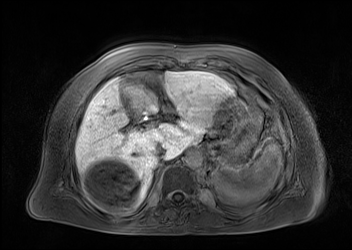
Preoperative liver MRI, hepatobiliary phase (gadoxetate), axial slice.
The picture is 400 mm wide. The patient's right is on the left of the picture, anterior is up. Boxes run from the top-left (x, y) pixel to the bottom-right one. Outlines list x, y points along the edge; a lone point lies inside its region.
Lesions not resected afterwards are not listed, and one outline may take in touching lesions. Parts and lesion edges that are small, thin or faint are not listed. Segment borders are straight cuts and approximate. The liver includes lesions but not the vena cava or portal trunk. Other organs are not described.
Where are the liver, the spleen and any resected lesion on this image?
The liver is seen at (76, 70) to (235, 212). The spleen lies at outline 269,144 276,145 279,157 277,158 274,178 267,189 255,193 240,193 225,189 217,183 216,177 223,170 240,174 254,165. The liver lesion lies at (83, 158) to (140, 212), in segment VI, 70 mm across on this slice, darker than the surrounding parenchyma.